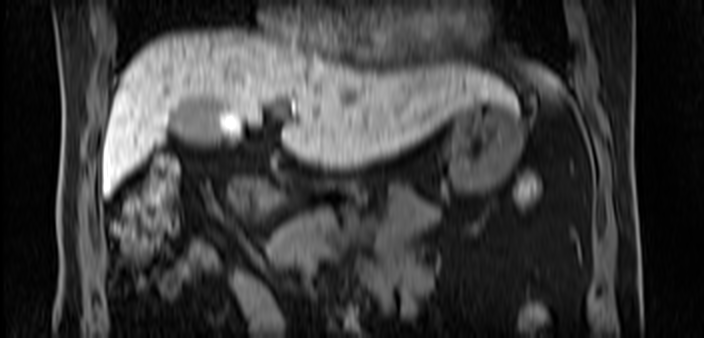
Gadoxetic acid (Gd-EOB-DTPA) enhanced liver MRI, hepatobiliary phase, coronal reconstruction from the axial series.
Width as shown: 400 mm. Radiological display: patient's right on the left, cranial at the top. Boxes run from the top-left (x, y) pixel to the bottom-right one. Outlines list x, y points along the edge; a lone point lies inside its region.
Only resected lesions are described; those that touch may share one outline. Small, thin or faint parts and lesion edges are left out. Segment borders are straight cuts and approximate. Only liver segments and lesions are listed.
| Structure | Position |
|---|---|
| segment II | (334, 91) |
| segment III | (328, 142) |
| segment IV | (264, 73) |
| segment V | (129, 139) |
| segment VIII | (168, 70) |
No lesion that was later resected is cut by this slice.